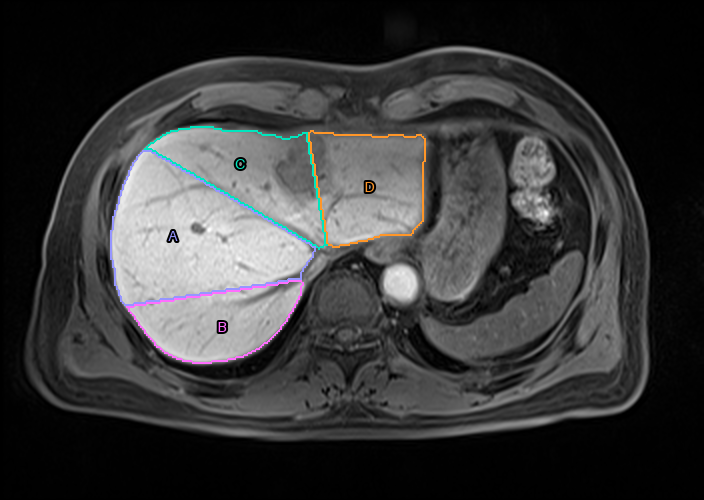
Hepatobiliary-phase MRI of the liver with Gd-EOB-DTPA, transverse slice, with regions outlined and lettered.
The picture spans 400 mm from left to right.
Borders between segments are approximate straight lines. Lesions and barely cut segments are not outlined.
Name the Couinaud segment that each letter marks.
A: Couinaud segment VIII
B: Couinaud segment VII
C: Couinaud segment IV
D: Couinaud segment II